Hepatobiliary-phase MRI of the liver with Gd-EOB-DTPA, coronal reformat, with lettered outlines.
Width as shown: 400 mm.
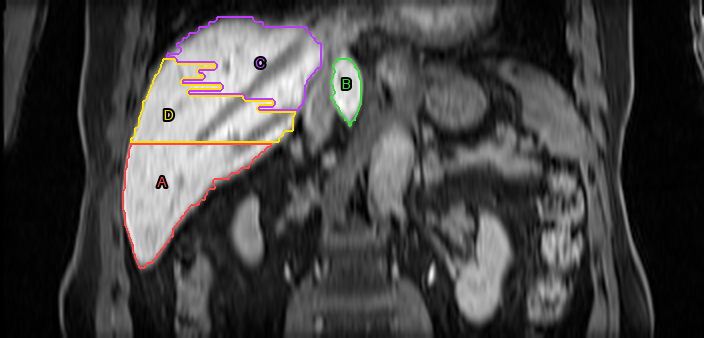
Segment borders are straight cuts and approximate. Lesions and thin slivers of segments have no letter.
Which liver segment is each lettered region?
A: segment VI
B: segment I
C: segment VIII
D: segment VII